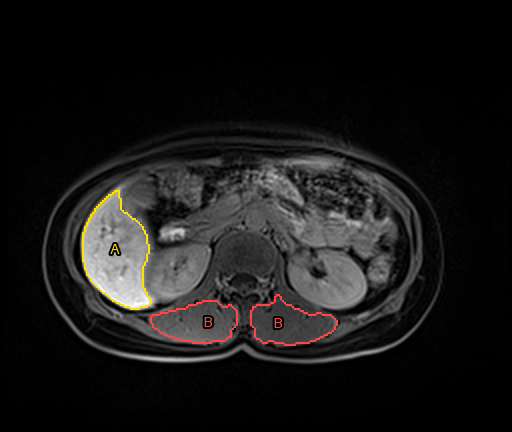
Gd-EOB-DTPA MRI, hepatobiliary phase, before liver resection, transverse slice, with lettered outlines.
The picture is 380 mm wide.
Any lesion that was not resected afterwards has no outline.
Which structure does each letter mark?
A: liver
B: paraspinal muscle group